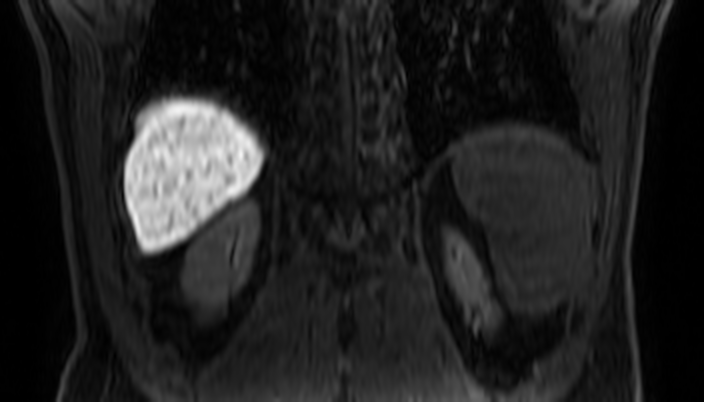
Preoperative liver MRI, hepatobiliary phase (gadoxetate), coronal reformatted image.
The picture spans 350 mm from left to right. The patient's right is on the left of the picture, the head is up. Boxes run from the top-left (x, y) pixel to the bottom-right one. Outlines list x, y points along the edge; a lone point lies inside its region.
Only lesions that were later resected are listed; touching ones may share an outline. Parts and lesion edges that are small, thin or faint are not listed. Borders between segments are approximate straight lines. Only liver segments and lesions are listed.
Segment VI (right posterior section, inferior) occupies outline 139,132 246,132 261,153 261,163 257,175 240,196 227,200 183,240 157,252 146,252 136,236 124,187 128,153. Segment VII (right posterior section, superior) lies at outline 166,101 207,101 209,105 215,105 217,109 225,109 239,125 243,125 245,131 141,132 140,121 144,113 148,113 150,109 156,109 158,105 164,105.
No lesion that was later resected is cut by this slice.